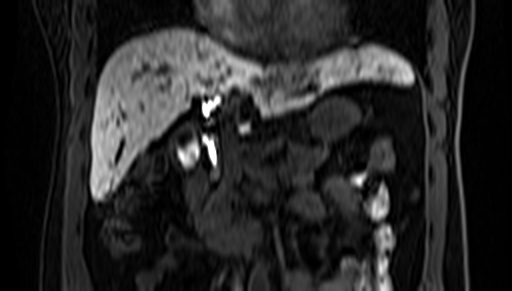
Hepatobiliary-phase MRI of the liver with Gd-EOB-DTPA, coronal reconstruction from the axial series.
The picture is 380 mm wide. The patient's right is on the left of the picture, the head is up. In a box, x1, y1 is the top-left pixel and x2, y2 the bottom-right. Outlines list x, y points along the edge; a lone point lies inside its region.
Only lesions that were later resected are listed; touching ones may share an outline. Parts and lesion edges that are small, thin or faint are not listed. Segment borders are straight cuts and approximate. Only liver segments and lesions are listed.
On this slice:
- Segment 2: (280, 78)
- Segment 3: (267, 105)
- Segment 4: (215, 69)
- Segment 5: (131, 126)
- Segment 8: (158, 68)
- Hepatic lesion: x1=262 y1=61 x2=307 y2=92; lying in segment 2; longest diameter 35 mm here; hypointense to the surrounding liver